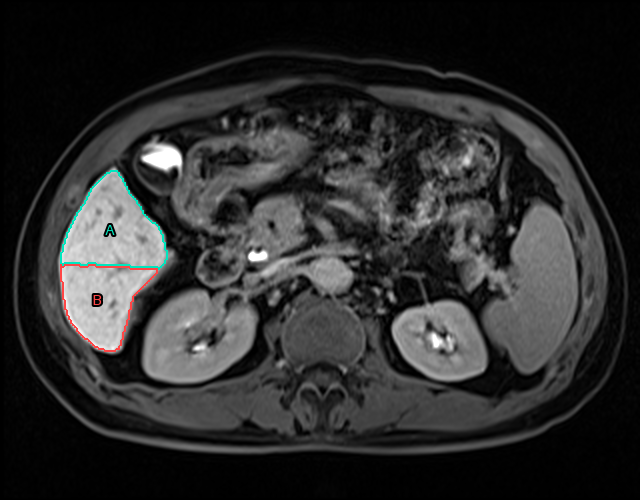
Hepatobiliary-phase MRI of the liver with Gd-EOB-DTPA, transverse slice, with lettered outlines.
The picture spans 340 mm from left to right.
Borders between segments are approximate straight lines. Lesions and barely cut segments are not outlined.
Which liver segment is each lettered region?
A: Couinaud segment V
B: Couinaud segment VI